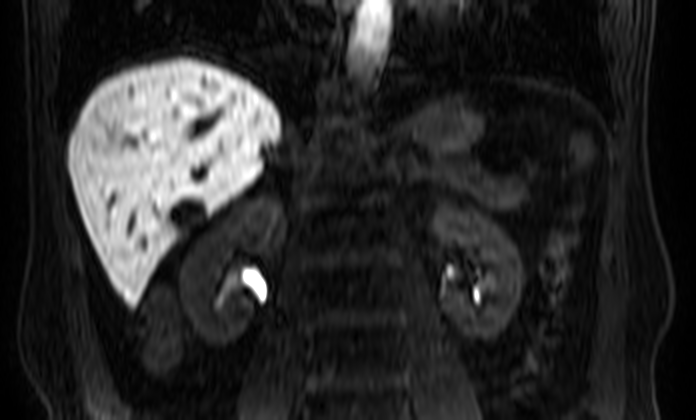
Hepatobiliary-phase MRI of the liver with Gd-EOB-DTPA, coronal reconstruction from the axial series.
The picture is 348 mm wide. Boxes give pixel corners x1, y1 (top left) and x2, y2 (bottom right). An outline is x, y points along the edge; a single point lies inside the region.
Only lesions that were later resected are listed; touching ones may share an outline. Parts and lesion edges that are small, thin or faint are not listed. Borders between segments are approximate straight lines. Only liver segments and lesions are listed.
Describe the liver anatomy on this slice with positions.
Couinaud segment V lies at outline 72,148 199,148 199,163 187,173 191,180 199,180 199,226 161,253 163,262 145,281 136,307 127,307 112,290 100,253 90,242 70,178. Couinaud segment VI occupies outline 200,148 202,155 204,148 269,148 263,157 261,174 251,181 253,186 231,195 230,203 223,203 202,223 200,180 210,174 210,165 200,163. Couinaud segment VII is seen at outline 161,60 202,60 228,68 233,76 258,80 251,86 264,88 263,94 273,97 269,102 281,113 277,146 210,147 214,141 198,122 200,113 180,83 162,78. Couinaud segment VIII occupies outline 139,64 159,64 161,78 167,84 180,84 185,89 201,117 197,122 213,141 209,147 68,146 70,133 80,122 82,109 96,85 104,84 121,68 136,68.
This slice passes through no resected lesion.